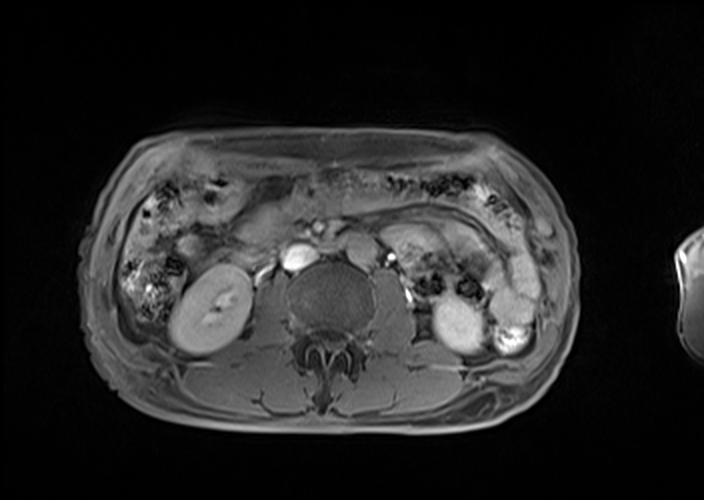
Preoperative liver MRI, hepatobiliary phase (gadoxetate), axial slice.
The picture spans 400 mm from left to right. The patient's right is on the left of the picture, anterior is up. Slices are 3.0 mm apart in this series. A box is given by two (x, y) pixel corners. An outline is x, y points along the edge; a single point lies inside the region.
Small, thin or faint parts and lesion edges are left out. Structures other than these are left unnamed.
The right paraspinal muscle group lies at (184, 354)-(317, 413). The left paraspinal muscle group is seen at (330, 362)-(459, 415).